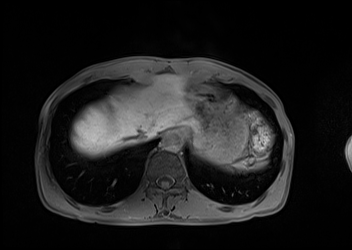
Preoperative liver MRI, hepatobiliary phase (gadoxetate): 6 axial slices through the liver, ordered from head to feet.
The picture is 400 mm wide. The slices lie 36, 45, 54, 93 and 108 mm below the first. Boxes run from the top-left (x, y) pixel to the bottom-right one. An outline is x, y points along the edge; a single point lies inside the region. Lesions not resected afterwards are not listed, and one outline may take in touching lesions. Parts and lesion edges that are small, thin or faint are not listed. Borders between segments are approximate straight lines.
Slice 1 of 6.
Cuts Couinaud segments I, II, IV, VII and VIII.
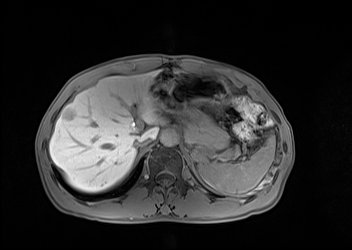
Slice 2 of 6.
Cuts Couinaud segments I, III, IV, VII and VIII. Focal liver lesion at (62, 107) to (76, 121), lying in Couinaud segment VIII, measuring 18 mm on this slice, hypointense to the surrounding liver.
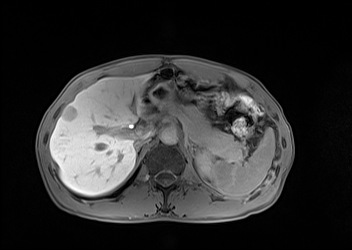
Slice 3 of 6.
Cuts Couinaud segments III, IV, V and VI. Focal liver lesion at (62, 105) to (77, 122), located in Couinaud segment V, measuring 21 mm on this slice, hypointense to the surrounding liver.
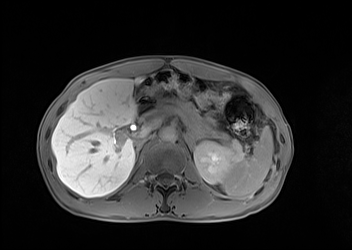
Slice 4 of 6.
Cuts Couinaud segments IV, V and VI.
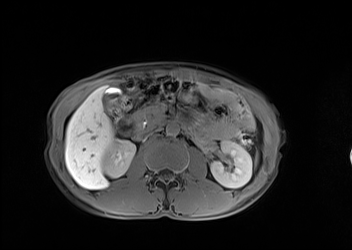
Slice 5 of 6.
Cuts Couinaud segments V and VI.
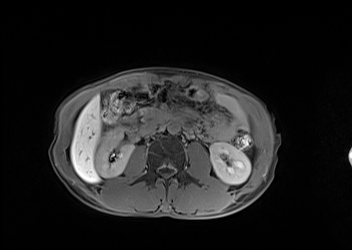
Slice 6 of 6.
Cuts the liver.
Impression: focal liver lesion in Couinaud segments V and VIII, up to 21 mm across; later resected. Histology of the resected specimen: hepatocellular carcinoma. Non-tumoral liver on pathology: fibrosis or cirrhosis.